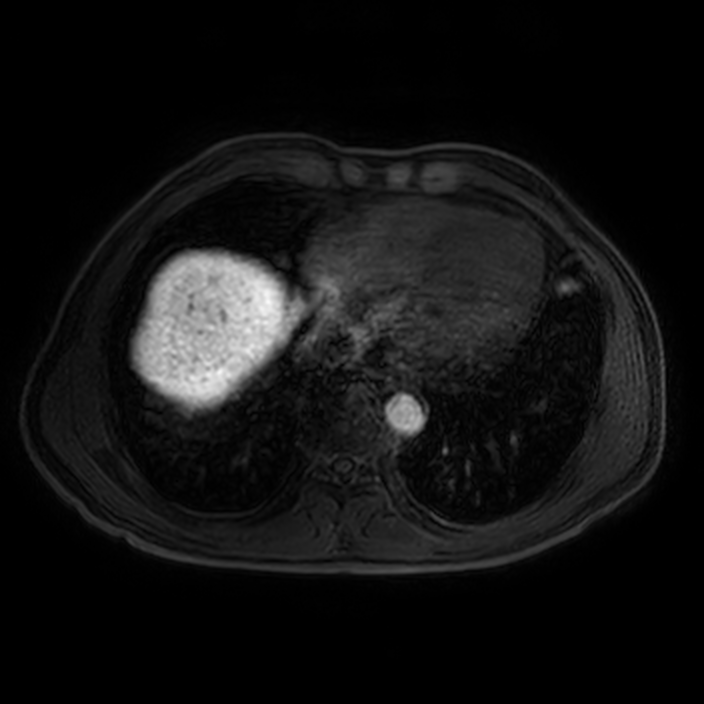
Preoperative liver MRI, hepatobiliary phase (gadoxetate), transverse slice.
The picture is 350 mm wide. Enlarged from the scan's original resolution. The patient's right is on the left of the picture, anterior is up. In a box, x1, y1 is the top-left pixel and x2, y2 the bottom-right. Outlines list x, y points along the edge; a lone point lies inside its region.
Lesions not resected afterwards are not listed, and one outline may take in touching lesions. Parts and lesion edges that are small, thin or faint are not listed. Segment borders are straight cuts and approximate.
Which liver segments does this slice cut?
Segments 4, 7 and 8.
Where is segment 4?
Outline 196,252 227,254 263,268 275,278 291,308 289,323 282,327 268,321 178,261 178,258.
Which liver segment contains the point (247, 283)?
Segment 4.
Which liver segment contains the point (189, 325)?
Segment 8.